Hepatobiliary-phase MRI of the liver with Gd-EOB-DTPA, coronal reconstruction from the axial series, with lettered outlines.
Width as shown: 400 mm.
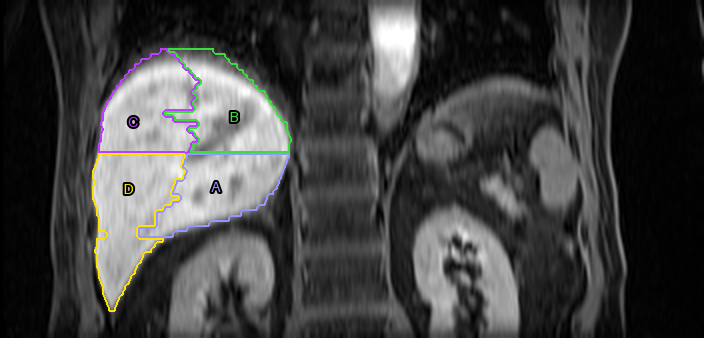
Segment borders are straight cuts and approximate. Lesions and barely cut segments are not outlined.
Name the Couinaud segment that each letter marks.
A: segment VI (right posterior section, inferior)
B: segment VII (right posterior section, superior)
C: segment VIII (right anterior section, superior)
D: segment V (right anterior section, inferior)